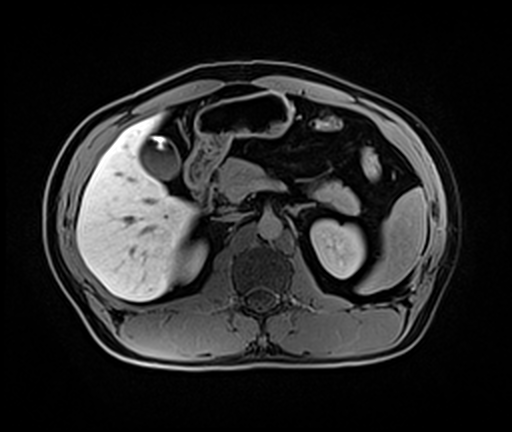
Gadoxetic acid (Gd-EOB-DTPA) enhanced liver MRI, hepatobiliary phase, axial image.
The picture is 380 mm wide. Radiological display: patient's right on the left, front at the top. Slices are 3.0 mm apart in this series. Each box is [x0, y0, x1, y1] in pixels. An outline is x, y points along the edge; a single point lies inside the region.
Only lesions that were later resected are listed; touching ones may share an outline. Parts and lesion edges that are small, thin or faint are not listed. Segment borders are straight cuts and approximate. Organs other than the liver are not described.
S4 lies at outline 154,116 159,116 159,121 153,126 153,129 143,139 140,139 130,129 132,126 135,126 136,124 139,124 140,122 147,120 148,118 153,118. S5 lies at outline 128,128 141,140 137,150 137,159 141,167 157,180 172,198 185,202 193,210 191,215 145,219 78,219 86,186 98,162 120,134. S6 lies at outline 180,216 191,216 191,219 185,235 175,248 175,261 169,283 157,297 134,301 112,293 94,275 80,253 78,220 145,220.
No resected lesion lies on this slice.